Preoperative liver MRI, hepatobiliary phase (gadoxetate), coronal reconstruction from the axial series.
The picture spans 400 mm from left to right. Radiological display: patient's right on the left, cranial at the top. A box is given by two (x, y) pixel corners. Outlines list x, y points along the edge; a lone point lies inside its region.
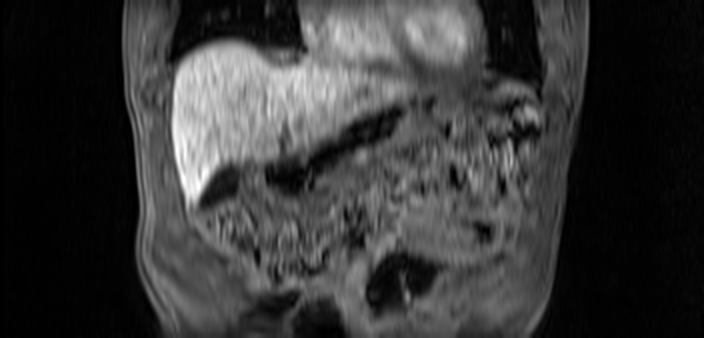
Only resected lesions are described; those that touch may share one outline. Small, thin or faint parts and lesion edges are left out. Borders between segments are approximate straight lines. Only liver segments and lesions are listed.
Segment 2 occupies (300, 69)-(411, 121). Segment 3: (288, 121)-(347, 147). Segment 4 occupies (196, 42)-(317, 189). Segment 5 occupies (172, 121)-(201, 210). Segment 8 occupies (174, 53)-(203, 120).
This slice passes through no resected lesion.